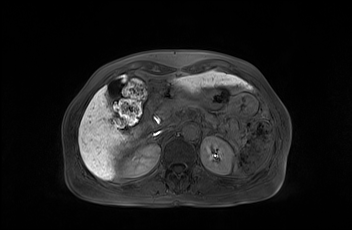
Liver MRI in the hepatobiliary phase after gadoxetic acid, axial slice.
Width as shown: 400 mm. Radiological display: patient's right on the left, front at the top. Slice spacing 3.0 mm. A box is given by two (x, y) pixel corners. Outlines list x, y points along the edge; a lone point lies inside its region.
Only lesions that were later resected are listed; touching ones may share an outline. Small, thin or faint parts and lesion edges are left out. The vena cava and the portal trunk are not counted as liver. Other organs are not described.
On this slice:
- Liver: box (79, 86)-(121, 179) and outline (211, 70) (215, 70) (222, 73) (232, 74) (235, 76) (237, 76) (239, 78) (248, 83) (249, 85) (251, 85) (252, 89) (248, 89) (240, 85) (214, 84) (208, 86) (203, 86) (194, 90) (190, 90) (188, 87) (180, 85) (174, 80) (182, 76) (198, 75)
- Spleen: (240, 121)-(271, 169)
- Right paraspinal musculature: (145, 188)
- Left paraspinal musculature: (206, 185)
No resected lesion lies on this slice.